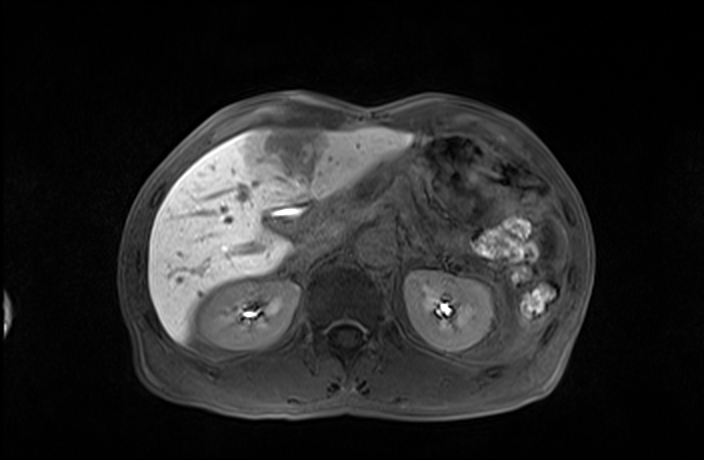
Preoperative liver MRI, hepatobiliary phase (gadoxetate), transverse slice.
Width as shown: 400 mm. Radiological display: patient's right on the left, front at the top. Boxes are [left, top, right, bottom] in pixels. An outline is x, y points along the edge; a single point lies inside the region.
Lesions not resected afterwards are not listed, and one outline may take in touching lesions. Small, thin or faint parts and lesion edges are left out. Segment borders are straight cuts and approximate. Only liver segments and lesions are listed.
{"segment I (caudate lobe)": "(327, 227)", "segment III (left lateral section, inferior)": "outline 368,126 415,132 415,139 409,149 384,161 363,181 320,201 316,197 308,134 349,132", "segment IV (left medial section)": "outline 262,128 299,130 307,134 315,197 268,209 262,215 262,210 210,151 242,132", "segment V (right anterior section, inferior)": "outline 208,152 219,160 261,210 267,223 289,242 289,253 283,259 150,251 150,232 160,202 178,178", "segment VI (right posterior section, inferior)": "outline 148,248 154,254 207,254 283,261 265,275 230,281 210,289 193,314 189,343 178,345 162,327 152,305 148,291", "lesion": "outline 276,130 299,130 309,136 309,153 301,167 290,169 266,151 264,142; in segment IV; measuring 27 mm on this slice; darker than the surrounding parenchyma"}